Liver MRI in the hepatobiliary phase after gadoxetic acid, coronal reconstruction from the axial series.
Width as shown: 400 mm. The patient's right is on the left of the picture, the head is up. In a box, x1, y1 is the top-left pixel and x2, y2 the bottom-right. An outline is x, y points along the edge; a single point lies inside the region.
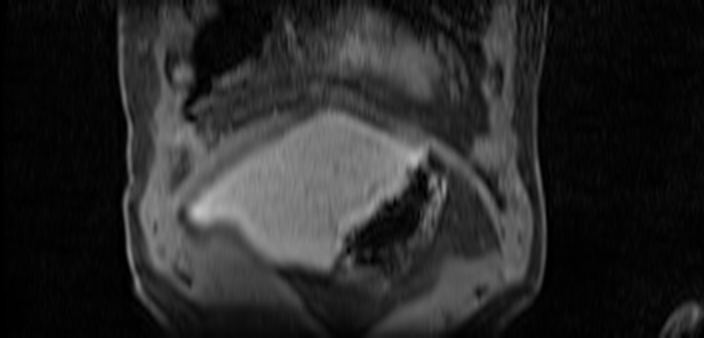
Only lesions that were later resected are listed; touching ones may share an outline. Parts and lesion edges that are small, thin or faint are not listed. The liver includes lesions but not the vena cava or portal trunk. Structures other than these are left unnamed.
The liver occupies x1=188 y1=111 x2=425 y2=268.
No resected lesion lies on this slice.